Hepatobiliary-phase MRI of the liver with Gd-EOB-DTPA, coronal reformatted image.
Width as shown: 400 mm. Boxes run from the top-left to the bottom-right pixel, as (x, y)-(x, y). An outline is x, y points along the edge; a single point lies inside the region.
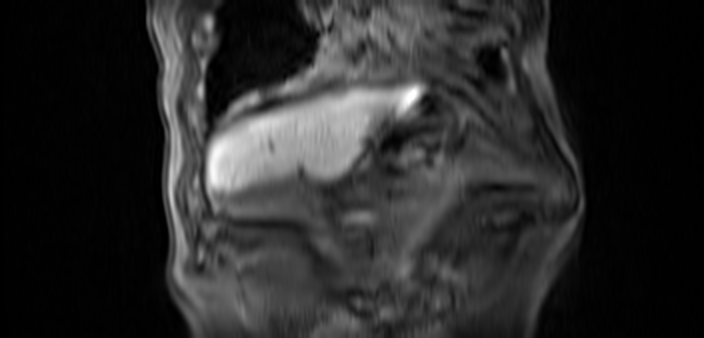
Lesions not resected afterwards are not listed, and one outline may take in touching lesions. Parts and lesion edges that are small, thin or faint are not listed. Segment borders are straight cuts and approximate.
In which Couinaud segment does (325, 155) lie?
S3.
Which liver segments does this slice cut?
S2, S3 and S4.
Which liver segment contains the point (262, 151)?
S4.
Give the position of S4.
Outline (291, 100) (316, 100) (319, 106) (327, 107) (305, 131) (293, 133) (297, 172) (280, 184) (247, 184) (237, 194) (216, 194) (207, 189) (206, 154) (216, 133) (228, 130) (224, 122) (249, 121) (265, 111) (280, 111).